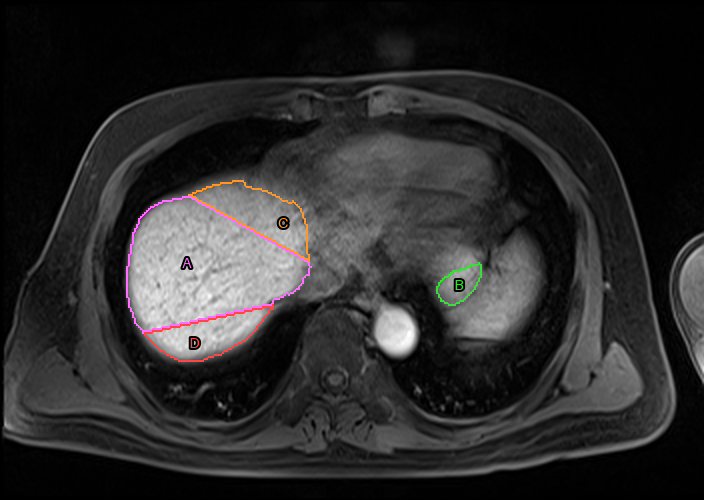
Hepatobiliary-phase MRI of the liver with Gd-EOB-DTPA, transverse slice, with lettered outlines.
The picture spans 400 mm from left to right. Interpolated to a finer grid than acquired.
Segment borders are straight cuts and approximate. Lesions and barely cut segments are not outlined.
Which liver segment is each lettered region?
A: segment VIII (right anterior section, superior)
B: segment II (left lateral section, superior)
C: segment IV (left medial section)
D: segment VII (right posterior section, superior)